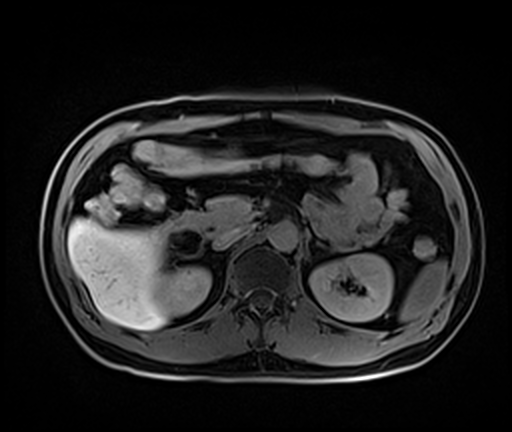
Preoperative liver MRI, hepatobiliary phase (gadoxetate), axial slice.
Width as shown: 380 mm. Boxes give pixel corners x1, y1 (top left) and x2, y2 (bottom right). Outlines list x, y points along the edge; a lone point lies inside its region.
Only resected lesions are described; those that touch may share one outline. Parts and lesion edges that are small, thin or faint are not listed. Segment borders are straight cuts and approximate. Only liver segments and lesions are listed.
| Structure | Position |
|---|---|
| S5 | outline 78,220 93,220 108,230 157,228 161,234 163,263 87,275 80,273 72,263 72,252 68,247 68,234 |
| S6 | outline 158,264 163,265 153,276 151,295 161,313 169,320 163,327 120,327 102,313 86,281 88,274 |
This slice passes through no resected lesion.